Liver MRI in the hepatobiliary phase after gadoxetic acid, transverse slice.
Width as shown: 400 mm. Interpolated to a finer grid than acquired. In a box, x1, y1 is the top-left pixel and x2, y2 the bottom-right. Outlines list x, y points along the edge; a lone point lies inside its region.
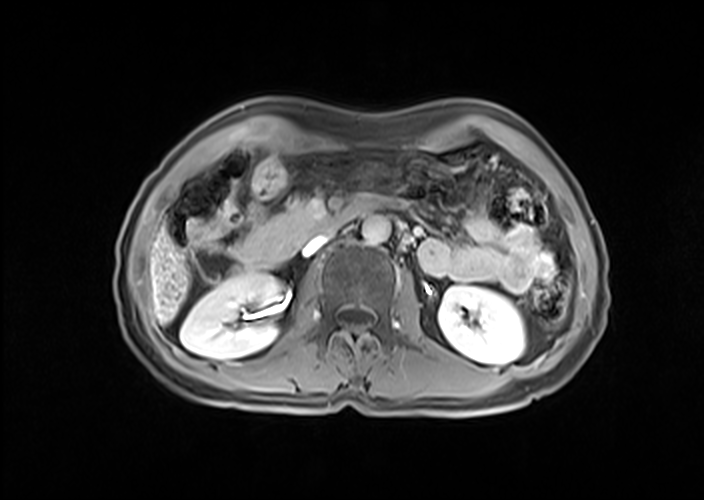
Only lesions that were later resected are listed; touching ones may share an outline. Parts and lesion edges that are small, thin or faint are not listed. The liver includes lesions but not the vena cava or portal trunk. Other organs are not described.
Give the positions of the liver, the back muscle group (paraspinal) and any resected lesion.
Liver: x1=150 y1=230 x2=189 y2=325. The right back muscle group (paraspinal) occupies x1=220 y1=346 x2=349 y2=395. The left back muscle group (paraspinal) is seen at x1=362 y1=352 x2=495 y2=397.